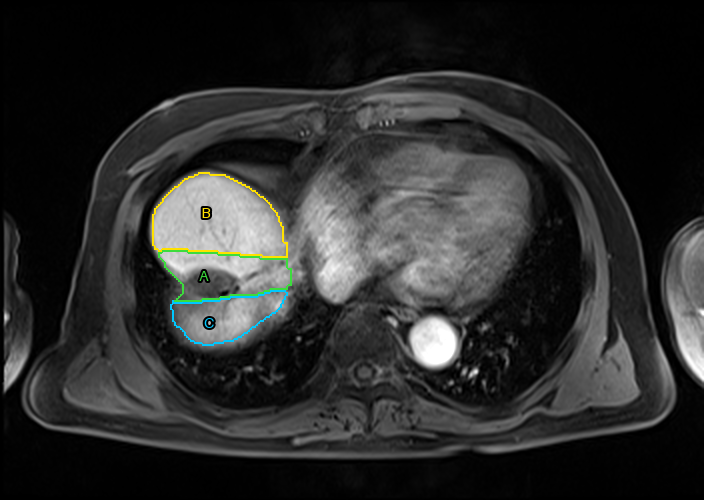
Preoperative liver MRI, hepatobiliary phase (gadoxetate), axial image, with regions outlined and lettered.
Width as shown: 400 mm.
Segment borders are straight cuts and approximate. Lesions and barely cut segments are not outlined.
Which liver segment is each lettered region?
A: Couinaud segment VIII
B: Couinaud segment IV
C: Couinaud segment VII